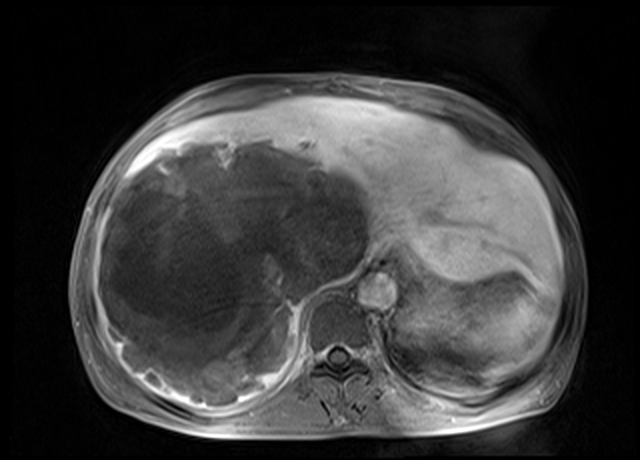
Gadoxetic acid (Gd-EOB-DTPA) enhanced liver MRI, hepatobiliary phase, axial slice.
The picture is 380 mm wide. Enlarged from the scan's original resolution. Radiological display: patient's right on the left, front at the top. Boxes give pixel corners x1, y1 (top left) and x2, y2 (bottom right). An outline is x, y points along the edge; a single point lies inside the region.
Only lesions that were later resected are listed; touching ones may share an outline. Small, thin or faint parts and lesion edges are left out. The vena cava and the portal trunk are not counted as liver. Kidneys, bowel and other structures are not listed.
Liver: x1=92 y1=96 x2=563 y2=411. The focal liver lesion is seen at x1=96 y1=138 x2=369 y2=407, 176 mm across on this slice, darker than the surrounding parenchyma.